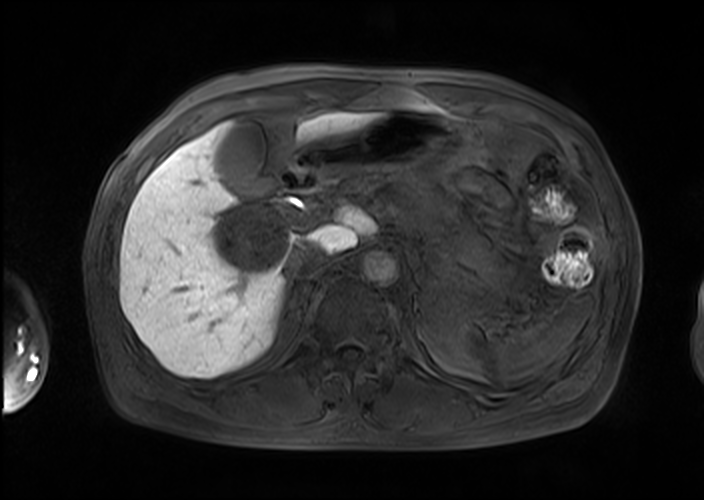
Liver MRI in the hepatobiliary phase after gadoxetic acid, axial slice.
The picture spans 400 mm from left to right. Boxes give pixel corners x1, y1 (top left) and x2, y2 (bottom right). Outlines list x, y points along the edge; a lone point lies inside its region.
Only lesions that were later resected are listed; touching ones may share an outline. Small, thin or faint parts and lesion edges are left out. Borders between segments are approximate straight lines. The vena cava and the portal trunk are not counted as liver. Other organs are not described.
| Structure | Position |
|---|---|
| liver | x1=120 y1=126 x2=295 y2=377 and x1=298 y1=112 x2=375 y2=137 and x1=308 y1=208 x2=373 y2=251 |
| spleen | outline 572,304 583,306 585,317 577,326 573,339 553,359 530,363 529,367 514,371 513,375 496,377 490,373 480,357 482,348 517,344 518,340 543,330 554,316 |
| hepatic lesion | x1=214 y1=208 x2=287 y2=271; lying in Couinaud segment V; 43 mm across on this slice; darker than the surrounding parenchyma |